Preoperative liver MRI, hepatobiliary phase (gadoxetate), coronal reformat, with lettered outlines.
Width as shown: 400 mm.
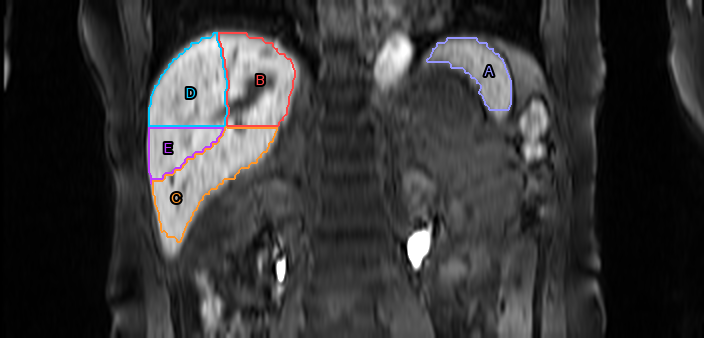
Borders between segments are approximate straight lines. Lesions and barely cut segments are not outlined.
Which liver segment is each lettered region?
A: Couinaud segment II
B: Couinaud segment VII
C: Couinaud segment VI
D: Couinaud segment VIII
E: Couinaud segment V